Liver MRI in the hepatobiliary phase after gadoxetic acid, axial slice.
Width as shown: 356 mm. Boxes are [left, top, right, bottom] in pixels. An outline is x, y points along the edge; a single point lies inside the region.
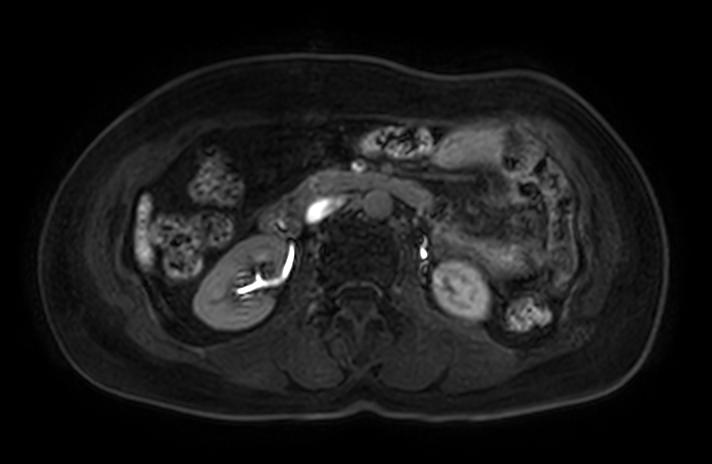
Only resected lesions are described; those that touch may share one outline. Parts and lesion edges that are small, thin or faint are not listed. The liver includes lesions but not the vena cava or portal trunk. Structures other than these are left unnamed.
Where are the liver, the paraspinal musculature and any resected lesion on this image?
The liver lies at (146, 207). Right paraspinal musculature: [210, 326, 355, 389]. The left paraspinal musculature occupies [378, 326, 517, 389].
No lesion that was later resected is cut by this slice.